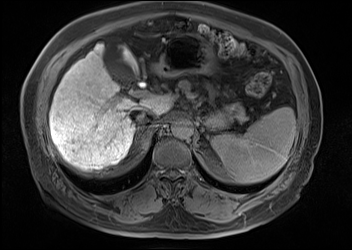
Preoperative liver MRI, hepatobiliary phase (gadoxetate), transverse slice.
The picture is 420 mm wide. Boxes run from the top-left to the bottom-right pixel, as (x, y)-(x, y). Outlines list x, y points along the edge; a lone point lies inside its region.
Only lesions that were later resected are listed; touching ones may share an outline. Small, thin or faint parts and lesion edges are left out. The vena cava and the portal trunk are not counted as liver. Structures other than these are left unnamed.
The liver lies at outline (99, 43) (104, 45) (101, 56) (103, 64) (115, 84) (119, 87) (119, 91) (112, 96) (112, 99) (118, 102) (124, 98) (128, 98) (136, 104) (124, 109) (125, 115) (134, 124) (134, 132) (125, 156) (118, 163) (109, 164) (100, 170) (87, 172) (67, 162) (55, 147) (50, 131) (49, 113) (55, 92) (62, 78) (73, 65) (85, 58) and outline (169, 93) (171, 95) (173, 99) (173, 103) (171, 107) (170, 107) (167, 110) (160, 114) (157, 114) (153, 110) (152, 108) (150, 108) (147, 106) (142, 106) (139, 104) (140, 102) (144, 100) (147, 100) (149, 97) (151, 96) (165, 95). Spleen: outline (280, 108) (291, 109) (293, 116) (292, 138) (286, 154) (269, 174) (254, 180) (238, 179) (227, 169) (214, 150) (212, 139) (216, 136) (225, 136) (226, 134) (227, 136) (228, 134) (230, 136) (243, 136) (262, 118).
No resected lesion lies on this slice.